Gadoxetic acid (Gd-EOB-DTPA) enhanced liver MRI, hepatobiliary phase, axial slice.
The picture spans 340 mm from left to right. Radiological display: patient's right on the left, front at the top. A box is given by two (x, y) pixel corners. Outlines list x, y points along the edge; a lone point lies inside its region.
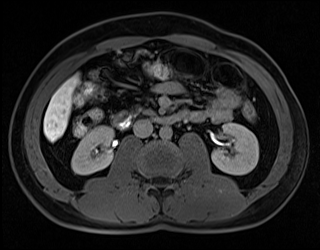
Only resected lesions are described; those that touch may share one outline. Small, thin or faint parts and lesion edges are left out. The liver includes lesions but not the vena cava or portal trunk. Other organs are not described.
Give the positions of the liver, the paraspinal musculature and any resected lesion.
Liver: outline (74, 76) (77, 77) (77, 82) (71, 93) (65, 128) (61, 135) (54, 140) (51, 140) (44, 131) (44, 118) (47, 108) (56, 91). The right paraspinal musculature occupies (79, 187)-(156, 222). Left paraspinal musculature: (165, 186)-(244, 221).
No lesion that was later resected is cut by this slice.